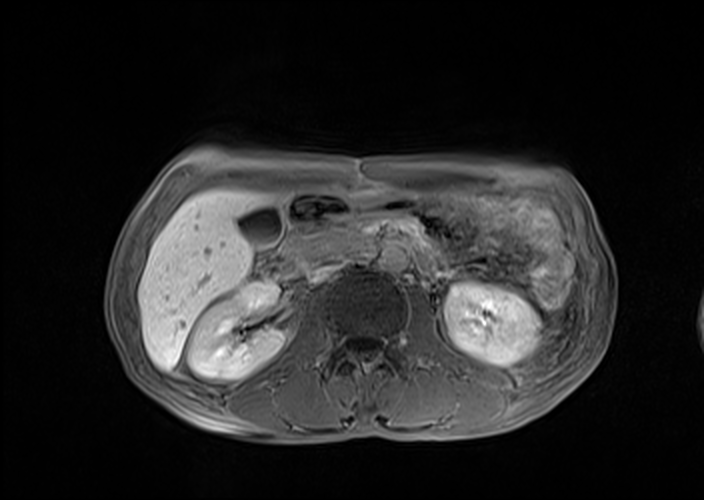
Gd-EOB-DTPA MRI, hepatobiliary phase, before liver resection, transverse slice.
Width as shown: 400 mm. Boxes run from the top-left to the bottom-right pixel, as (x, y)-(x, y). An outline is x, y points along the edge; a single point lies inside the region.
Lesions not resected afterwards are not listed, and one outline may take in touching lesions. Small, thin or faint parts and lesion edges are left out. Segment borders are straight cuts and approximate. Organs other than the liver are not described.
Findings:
- Segment 5: outline (218, 186) (237, 190) (249, 206) (241, 215) (235, 216) (239, 233) (251, 246) (249, 271) (241, 276) (233, 289) (203, 307) (144, 321) (138, 290) (148, 254) (158, 234) (164, 231) (168, 220) (188, 198)
- Segment 6: outline (198, 308) (201, 309) (181, 346) (179, 363) (169, 371) (160, 371) (146, 353) (142, 322)
No resected lesion lies on this slice.